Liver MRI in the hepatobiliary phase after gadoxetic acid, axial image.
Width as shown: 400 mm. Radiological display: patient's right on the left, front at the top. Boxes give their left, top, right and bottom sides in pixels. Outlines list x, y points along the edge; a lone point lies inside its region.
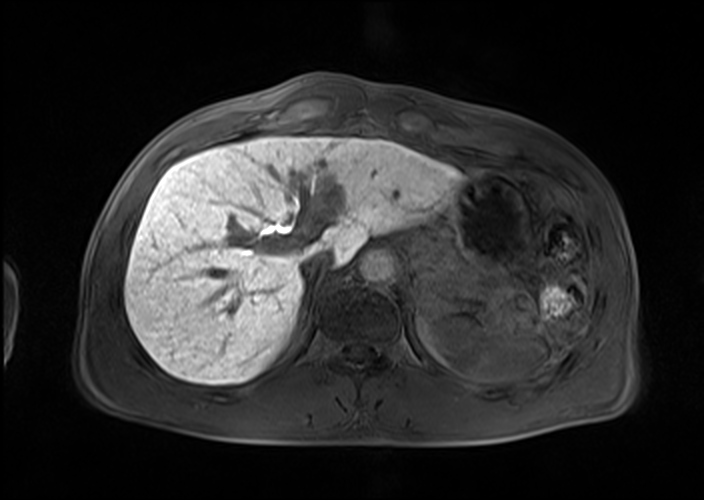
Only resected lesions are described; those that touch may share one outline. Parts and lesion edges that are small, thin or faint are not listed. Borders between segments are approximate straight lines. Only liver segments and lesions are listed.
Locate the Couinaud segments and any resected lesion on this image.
Segment 1: (343, 240). Segment 2 lies at (380, 186). Segment 4: (275, 174). Segment 7 is seen at (222, 328). Segment 8 lies at (192, 226). The liver lesion occupies left=312, top=174, right=345, bottom=221, in segment 2, measuring 28 mm on this slice, hypointense relative to the liver.